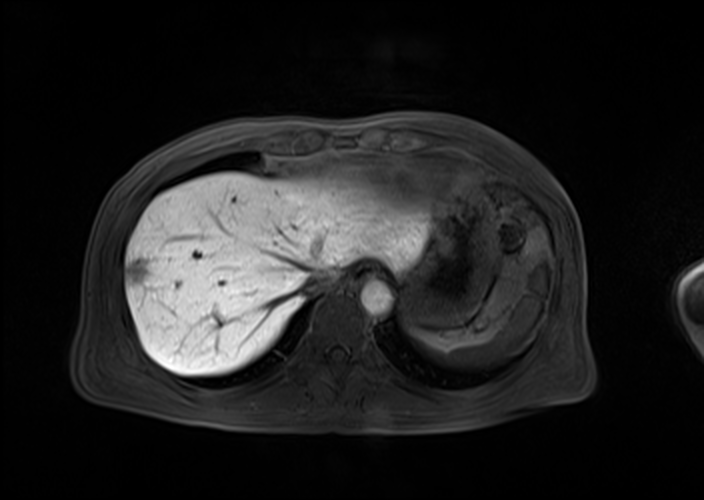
Gd-EOB-DTPA MRI, hepatobiliary phase, before liver resection, axial image.
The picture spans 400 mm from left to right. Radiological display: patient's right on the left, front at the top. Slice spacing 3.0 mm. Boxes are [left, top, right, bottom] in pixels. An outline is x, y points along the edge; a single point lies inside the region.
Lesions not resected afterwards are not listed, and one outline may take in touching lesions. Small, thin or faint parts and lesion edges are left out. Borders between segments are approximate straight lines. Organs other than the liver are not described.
Couinaud segment II lies at (341, 232). Couinaud segment IV is seen at (274, 216). Couinaud segment VII lies at (223, 347). Couinaud segment VIII is seen at (179, 274). The liver lesion occupies [126, 258, 145, 283], lying in Couinaud segment VIII, 15 mm across on this slice, hypointense to the surrounding liver.